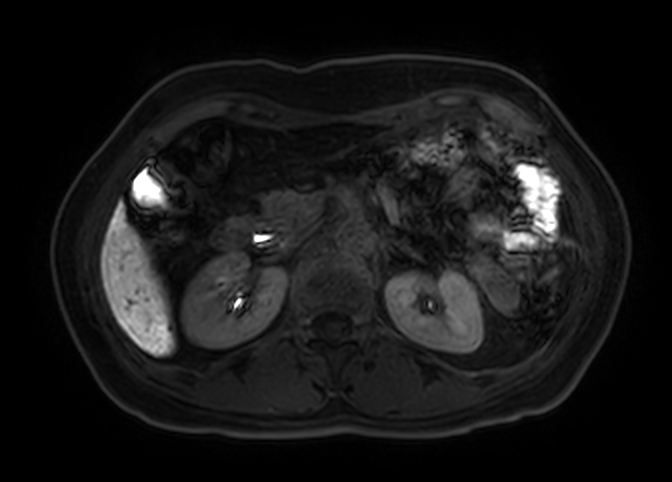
Gadoxetic acid (Gd-EOB-DTPA) enhanced liver MRI, hepatobiliary phase, axial slice.
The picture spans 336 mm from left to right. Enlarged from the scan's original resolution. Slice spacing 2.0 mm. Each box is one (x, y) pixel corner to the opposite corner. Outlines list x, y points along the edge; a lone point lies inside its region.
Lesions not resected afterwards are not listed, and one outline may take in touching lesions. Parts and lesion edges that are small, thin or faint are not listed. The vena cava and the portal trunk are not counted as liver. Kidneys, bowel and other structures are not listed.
{"liver": "(102, 204) to (171, 353)"}